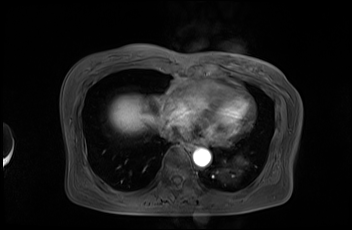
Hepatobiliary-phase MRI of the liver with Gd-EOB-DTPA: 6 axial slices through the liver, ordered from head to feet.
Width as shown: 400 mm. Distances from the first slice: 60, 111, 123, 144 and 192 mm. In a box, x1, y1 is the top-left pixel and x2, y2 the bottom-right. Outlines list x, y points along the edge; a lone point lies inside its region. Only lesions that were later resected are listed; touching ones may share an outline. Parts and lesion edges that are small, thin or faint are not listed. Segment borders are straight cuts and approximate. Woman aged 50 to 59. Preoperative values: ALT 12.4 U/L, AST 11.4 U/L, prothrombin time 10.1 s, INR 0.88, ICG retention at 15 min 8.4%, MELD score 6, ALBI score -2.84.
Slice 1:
Seen here: segment VIII.
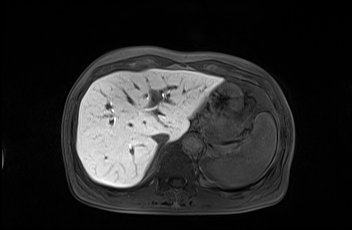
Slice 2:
Seen here: segments I, II, IV, VII and VIII.
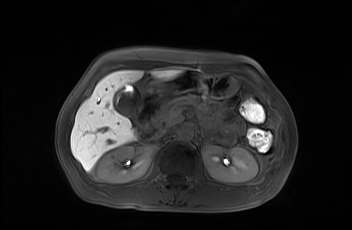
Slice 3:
Seen here: segments III, IV, V and VI.
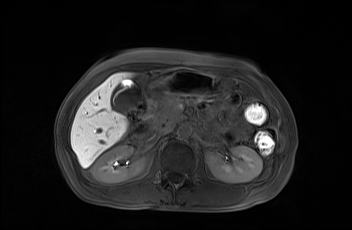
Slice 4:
Seen here: segments IV, V and VI.
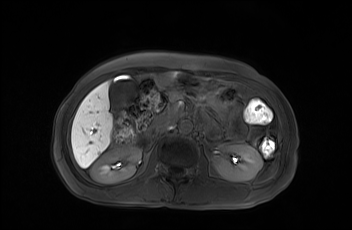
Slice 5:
Seen here: segments V and VI. Focal liver lesion at x1=92 y1=122 x2=101 y2=128, in segment V, 12 mm across on this slice.
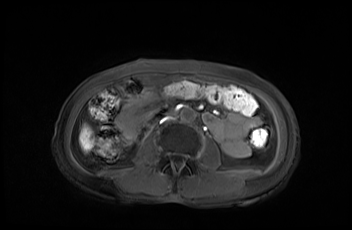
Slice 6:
Seen here: the liver.
Overall: focal liver lesion in segment V, up to 12 mm across; later resected. Histology of the resected specimen: focal nodular hyperplasia.
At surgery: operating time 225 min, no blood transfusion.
Outcome: no grade B/C post-hepatectomy liver failure.